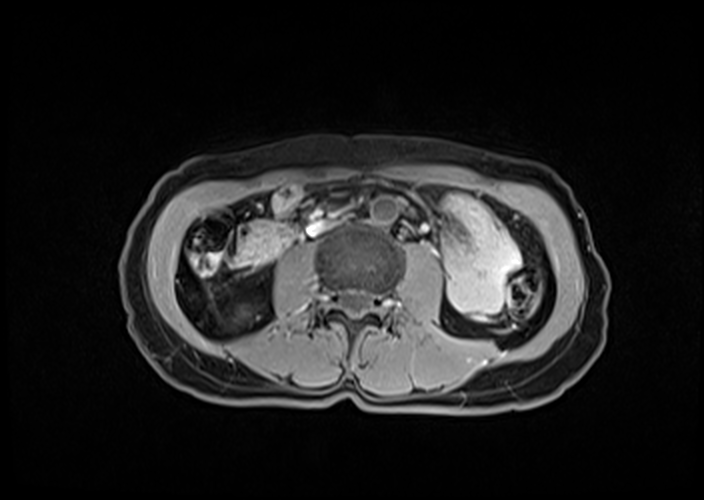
Liver MRI in the hepatobiliary phase after gadoxetic acid, axial slice.
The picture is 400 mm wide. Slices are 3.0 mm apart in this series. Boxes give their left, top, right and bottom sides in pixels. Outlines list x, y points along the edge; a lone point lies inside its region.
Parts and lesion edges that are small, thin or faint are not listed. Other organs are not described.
The right paraspinal muscle group (erector spinae) lies at left=250, top=334, right=343, bottom=385. The left paraspinal muscle group (erector spinae) occupies left=358, top=336, right=473, bottom=397.